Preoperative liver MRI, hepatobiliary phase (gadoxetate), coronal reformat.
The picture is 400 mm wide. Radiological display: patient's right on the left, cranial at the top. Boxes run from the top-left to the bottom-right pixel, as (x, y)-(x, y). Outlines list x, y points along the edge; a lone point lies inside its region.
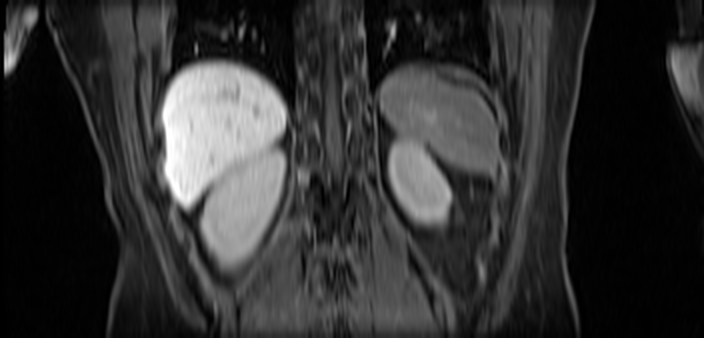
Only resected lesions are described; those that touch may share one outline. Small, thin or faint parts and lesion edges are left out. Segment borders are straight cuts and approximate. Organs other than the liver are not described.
S6 occupies outline (164, 132) (283, 132) (283, 135) (268, 152) (261, 152) (259, 157) (243, 157) (240, 163) (227, 168) (220, 179) (214, 179) (207, 186) (196, 205) (183, 210) (176, 200) (170, 199) (170, 186) (162, 172). S7: outline (219, 58) (226, 58) (229, 63) (244, 63) (247, 69) (254, 69) (261, 79) (268, 79) (279, 91) (287, 107) (284, 131) (162, 130) (160, 112) (170, 80) (178, 77) (178, 70) (185, 63) (216, 63).
No lesion that was later resected is cut by this slice.